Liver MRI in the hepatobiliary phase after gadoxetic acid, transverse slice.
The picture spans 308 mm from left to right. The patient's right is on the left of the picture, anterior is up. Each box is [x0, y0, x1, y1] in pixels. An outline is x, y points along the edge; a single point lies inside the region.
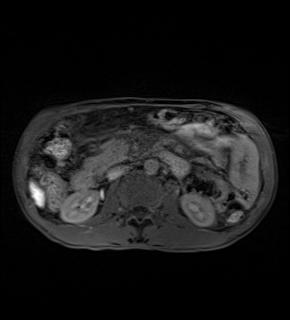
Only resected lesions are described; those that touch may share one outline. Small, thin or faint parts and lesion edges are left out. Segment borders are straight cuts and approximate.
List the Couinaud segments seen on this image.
Segment VI.
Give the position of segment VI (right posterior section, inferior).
Outline 34,190 38,190 41,192 43,198 42,204 39,205 36,202 36,200 33,196 33,192 32,191.